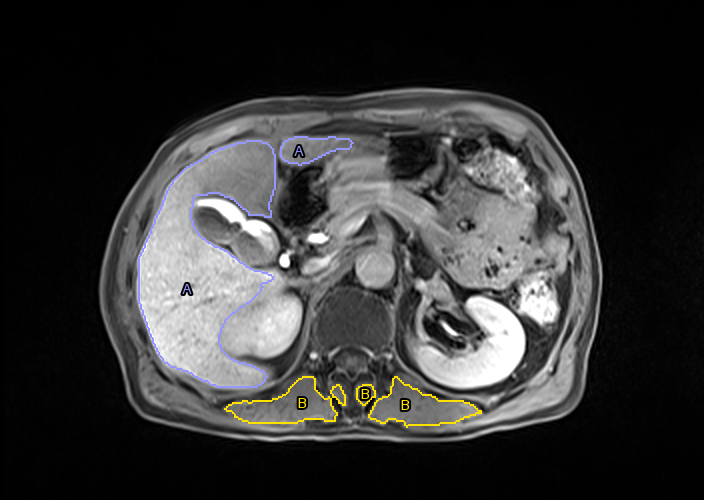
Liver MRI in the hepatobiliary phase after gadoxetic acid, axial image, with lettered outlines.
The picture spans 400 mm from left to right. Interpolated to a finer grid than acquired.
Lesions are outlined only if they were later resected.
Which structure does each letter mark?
A: liver
B: paraspinal muscle group